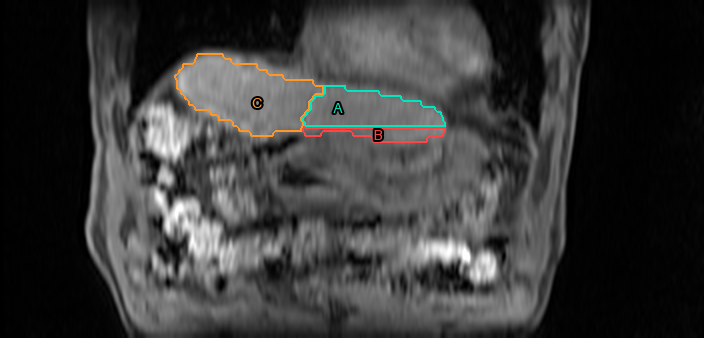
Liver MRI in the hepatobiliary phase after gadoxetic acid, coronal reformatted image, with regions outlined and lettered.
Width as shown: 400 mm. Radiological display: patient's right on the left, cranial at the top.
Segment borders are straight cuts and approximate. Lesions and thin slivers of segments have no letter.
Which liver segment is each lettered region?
A: segment II
B: segment III
C: segment IV